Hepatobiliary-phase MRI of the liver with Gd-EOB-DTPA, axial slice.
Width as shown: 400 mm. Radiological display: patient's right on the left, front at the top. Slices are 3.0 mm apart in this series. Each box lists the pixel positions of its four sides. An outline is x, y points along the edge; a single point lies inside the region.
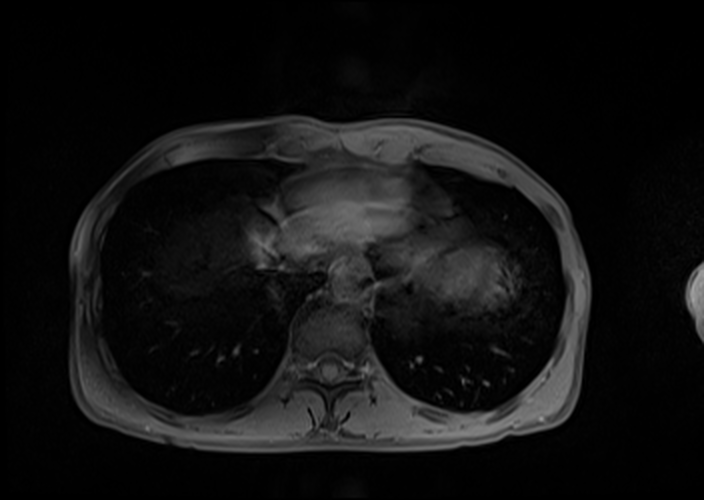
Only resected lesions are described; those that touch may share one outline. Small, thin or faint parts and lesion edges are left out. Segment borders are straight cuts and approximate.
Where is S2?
(350, 220).
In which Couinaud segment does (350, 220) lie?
S2.
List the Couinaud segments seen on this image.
S2.